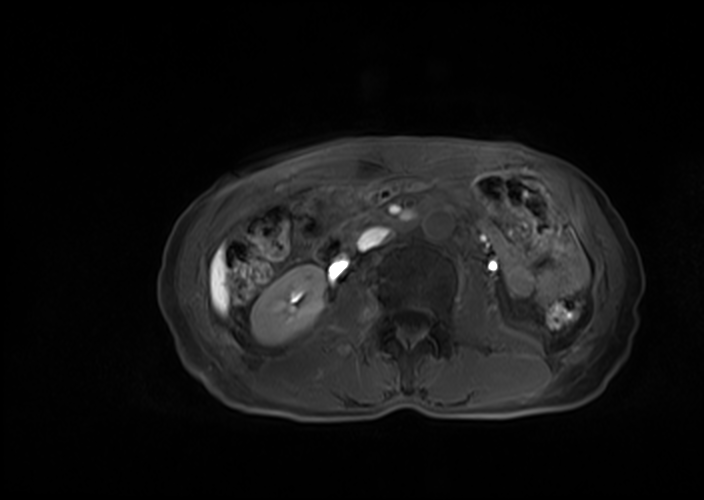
Liver MRI in the hepatobiliary phase after gadoxetic acid, axial slice.
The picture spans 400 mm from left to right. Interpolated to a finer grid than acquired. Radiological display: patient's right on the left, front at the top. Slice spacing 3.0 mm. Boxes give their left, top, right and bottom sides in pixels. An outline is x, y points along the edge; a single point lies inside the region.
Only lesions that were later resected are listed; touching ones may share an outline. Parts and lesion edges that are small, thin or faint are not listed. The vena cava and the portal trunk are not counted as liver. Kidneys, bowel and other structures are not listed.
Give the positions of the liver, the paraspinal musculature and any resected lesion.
The liver occupies outline (222, 246) (223, 275) (225, 276) (225, 301) (227, 302) (227, 311) (225, 313) (222, 313) (212, 301) (212, 262) (214, 261) (216, 252). The right paraspinal musculature is seen at (326, 376). Left paraspinal musculature: outline (456, 352) (498, 358) (541, 358) (545, 379) (529, 395) (515, 399) (420, 399) (414, 389) (416, 366) (428, 354) (447, 358).
No resected lesion lies on this slice.